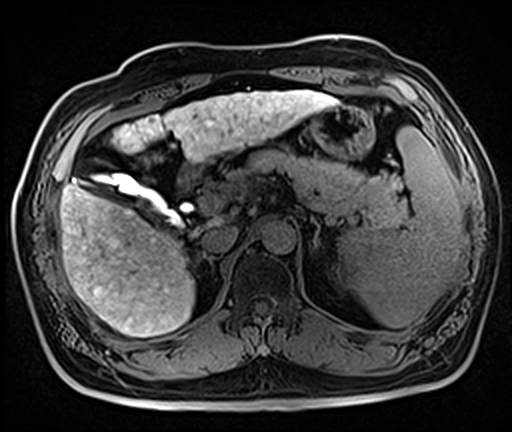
Gadoxetic acid (Gd-EOB-DTPA) enhanced liver MRI, hepatobiliary phase, axial image.
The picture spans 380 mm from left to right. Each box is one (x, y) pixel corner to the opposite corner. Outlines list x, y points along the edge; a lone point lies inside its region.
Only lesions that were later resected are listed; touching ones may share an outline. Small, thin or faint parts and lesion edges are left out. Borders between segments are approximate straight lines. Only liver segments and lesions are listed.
On this slice:
- Segment 3: (164, 90) to (335, 161)
- Segment 4: (114, 116) to (163, 151)
- Segment 5: outline 68,186 77,186 96,198 131,210 156,232 175,240 179,244 179,253 66,273 60,204 62,194
- Segment 6: (68, 254) to (193, 337)